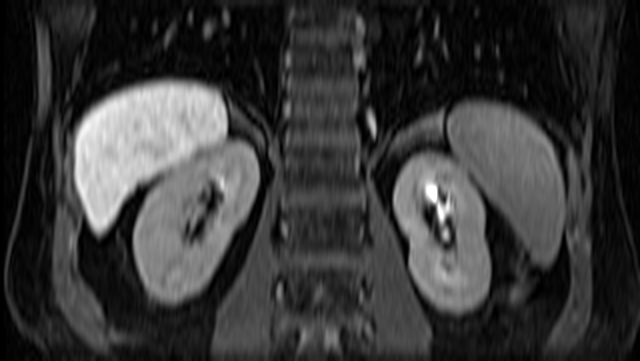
Hepatobiliary-phase MRI of the liver with Gd-EOB-DTPA, coronal reformatted image.
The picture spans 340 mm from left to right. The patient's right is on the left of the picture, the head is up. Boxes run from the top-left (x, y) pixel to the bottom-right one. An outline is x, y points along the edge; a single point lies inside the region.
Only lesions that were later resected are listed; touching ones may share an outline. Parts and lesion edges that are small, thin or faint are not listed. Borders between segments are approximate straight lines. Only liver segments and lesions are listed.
Segment VI (right posterior section, inferior): outline 77,141 215,141 215,145 199,146 182,163 161,168 151,179 141,179 123,198 111,224 104,230 95,230 76,184. Segment VII (right posterior section, superior) occupies (78, 79) to (225, 140).